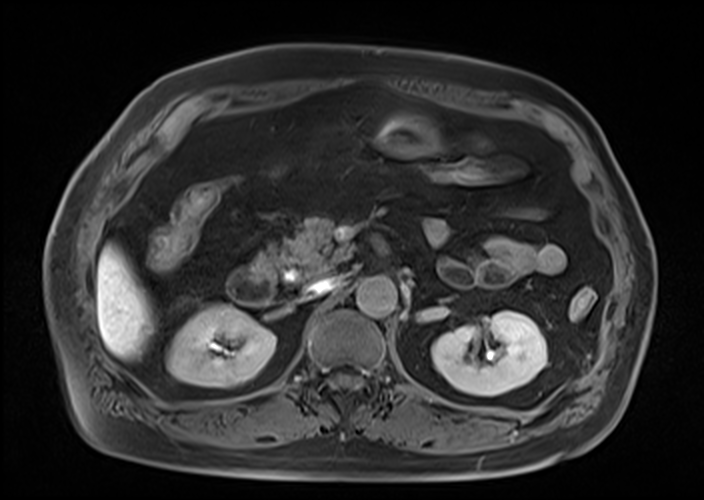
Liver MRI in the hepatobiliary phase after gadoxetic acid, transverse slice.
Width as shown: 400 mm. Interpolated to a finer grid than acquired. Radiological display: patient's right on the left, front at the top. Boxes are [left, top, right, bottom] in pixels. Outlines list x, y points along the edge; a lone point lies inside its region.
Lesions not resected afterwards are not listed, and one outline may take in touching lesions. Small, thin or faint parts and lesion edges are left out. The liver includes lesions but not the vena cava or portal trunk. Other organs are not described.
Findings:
- Liver: outline 110,238 119,244 133,279 145,296 151,320 151,333 145,345 129,359 116,357 106,347 96,327 98,256 100,248
- Right paraspinal muscle group (erector spinae): outline 278,398 291,400 304,416 316,406 329,406 337,419 311,437 283,443 260,435 249,445 218,445 176,429 182,412 235,408 245,416 248,408 257,410
- Left paraspinal muscle group (erector spinae): outline 394,402 409,402 434,418 445,418 452,424 487,420 511,425 493,445 457,453 428,453 394,447 389,441 370,441 350,421 350,416 360,406 369,408 374,416 385,416